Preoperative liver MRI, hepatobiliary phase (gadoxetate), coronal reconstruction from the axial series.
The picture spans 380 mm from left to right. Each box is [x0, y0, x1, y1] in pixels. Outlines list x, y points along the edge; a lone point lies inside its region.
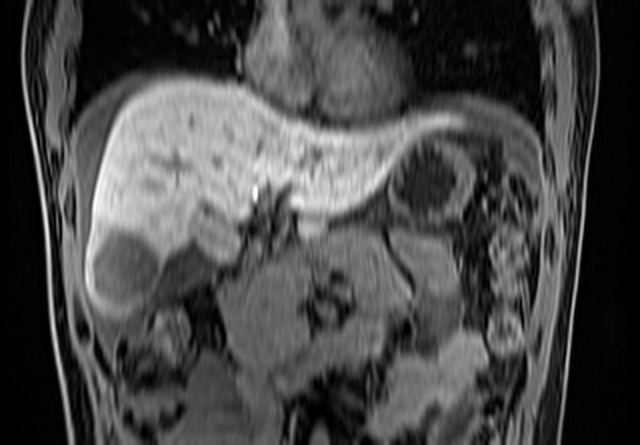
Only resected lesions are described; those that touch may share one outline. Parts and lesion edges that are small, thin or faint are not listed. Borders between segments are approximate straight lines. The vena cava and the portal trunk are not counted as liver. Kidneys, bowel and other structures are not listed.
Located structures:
- Liver: outline 157,76 228,81 277,116 314,131 367,131 421,111 458,111 465,125 427,130 410,141 351,211 319,216 312,237 300,231 292,186 259,191 247,216 199,206 189,241 163,259 145,307 122,323 103,323 86,281 96,183 122,107
- Lesion: outline 112,228 145,233 159,264 155,291 145,294 149,302 120,323 111,323 105,313 95,313 92,307 98,294 92,291 94,269 90,259 98,256 98,244; in segment V; 58 mm across on this slice; darker than the surrounding parenchyma